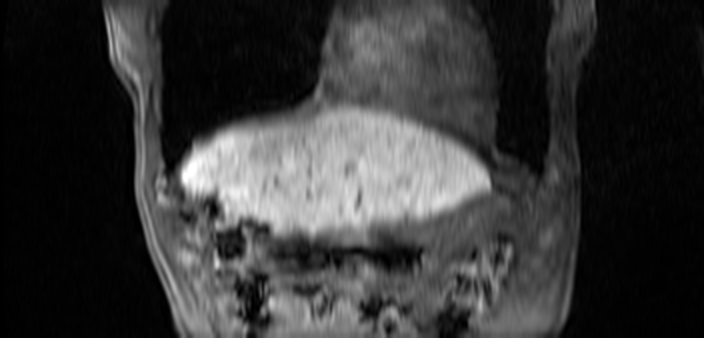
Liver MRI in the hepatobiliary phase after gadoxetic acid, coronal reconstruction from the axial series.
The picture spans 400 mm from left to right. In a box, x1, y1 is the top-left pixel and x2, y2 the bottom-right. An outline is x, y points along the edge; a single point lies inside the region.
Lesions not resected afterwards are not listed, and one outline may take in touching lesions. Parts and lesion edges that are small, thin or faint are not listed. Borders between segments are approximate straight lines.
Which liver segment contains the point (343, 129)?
Segment II.
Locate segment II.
Outline 327,106 406,111 435,132 452,137 455,143 463,143 471,152 312,152 310,128 320,125 316,117.
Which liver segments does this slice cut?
Segments II, III and IV.
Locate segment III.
Outline 299,153 474,153 479,164 487,165 491,188 469,200 466,210 451,210 432,221 373,221 364,231 271,231 266,221 261,226 249,216 220,209 218,191 231,174 264,174 265,164.